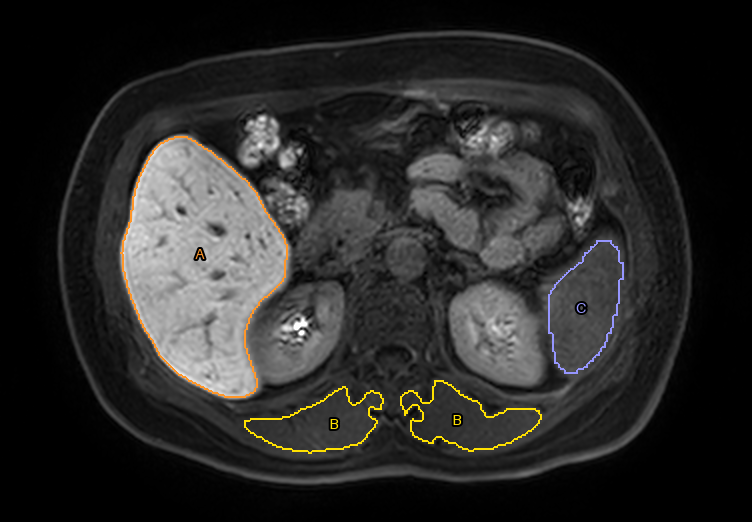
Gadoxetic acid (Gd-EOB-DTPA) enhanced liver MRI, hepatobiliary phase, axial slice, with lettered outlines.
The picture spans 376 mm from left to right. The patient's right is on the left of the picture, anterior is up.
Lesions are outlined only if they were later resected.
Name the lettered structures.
A: liver
B: paraspinal musculature
C: spleen